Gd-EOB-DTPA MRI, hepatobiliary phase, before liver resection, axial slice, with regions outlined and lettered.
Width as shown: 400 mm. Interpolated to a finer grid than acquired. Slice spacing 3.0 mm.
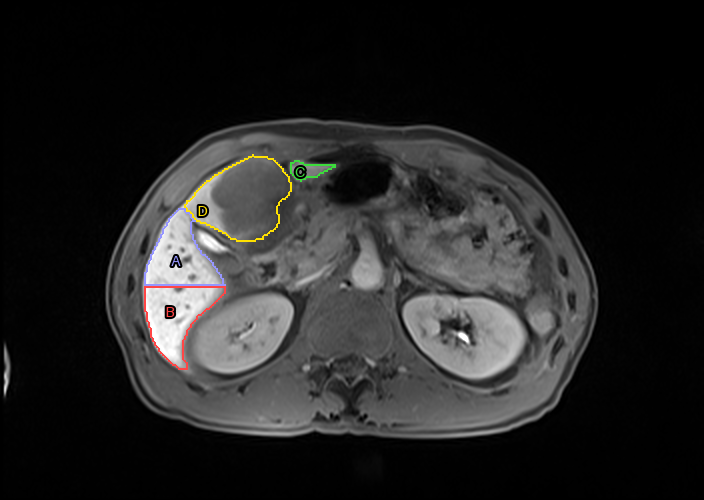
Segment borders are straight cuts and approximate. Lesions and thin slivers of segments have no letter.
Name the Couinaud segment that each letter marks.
A: Couinaud segment V
B: Couinaud segment VI
C: Couinaud segment III
D: Couinaud segment IV